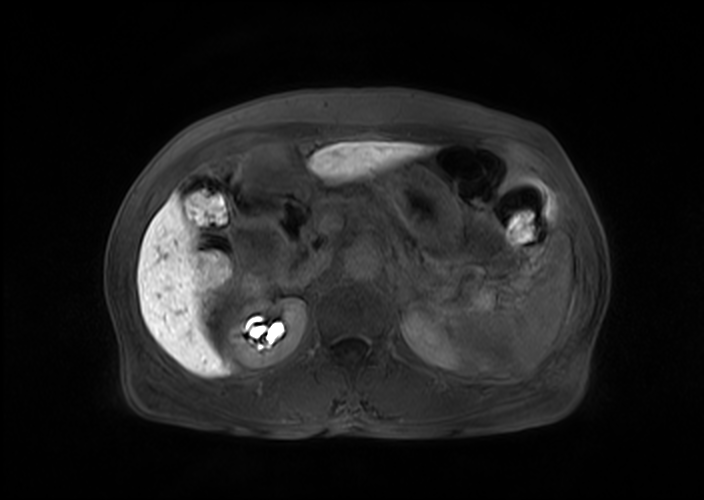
Gd-EOB-DTPA MRI, hepatobiliary phase, before liver resection, transverse slice.
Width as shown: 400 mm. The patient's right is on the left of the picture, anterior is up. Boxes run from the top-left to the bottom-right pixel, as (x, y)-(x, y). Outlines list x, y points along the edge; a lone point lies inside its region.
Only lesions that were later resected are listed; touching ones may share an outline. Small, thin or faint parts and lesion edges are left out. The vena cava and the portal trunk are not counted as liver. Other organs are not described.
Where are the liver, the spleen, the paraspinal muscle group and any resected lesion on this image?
The liver is seen at outline (170, 198) (175, 198) (179, 204) (181, 219) (191, 236) (195, 273) (203, 284) (199, 300) (201, 331) (225, 368) (225, 375) (196, 375) (154, 337) (142, 315) (138, 291) (142, 242) (152, 220) and point (271, 168) and box (308, 142)-(431, 177). The spleen is seen at outline (550, 260) (561, 264) (565, 281) (569, 282) (563, 315) (557, 322) (553, 339) (537, 355) (520, 357) (516, 355) (511, 339) (492, 331) (492, 318) (511, 314) (528, 297) (532, 286) (538, 285). Right paraspinal muscle group: (312, 392). The left paraspinal muscle group lies at (406, 394). Lesion: (240, 144)-(301, 193), 36 mm across on this slice, hypointense relative to the liver.